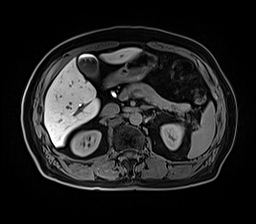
Gadoxetic acid (Gd-EOB-DTPA) enhanced liver MRI, hepatobiliary phase, axial image.
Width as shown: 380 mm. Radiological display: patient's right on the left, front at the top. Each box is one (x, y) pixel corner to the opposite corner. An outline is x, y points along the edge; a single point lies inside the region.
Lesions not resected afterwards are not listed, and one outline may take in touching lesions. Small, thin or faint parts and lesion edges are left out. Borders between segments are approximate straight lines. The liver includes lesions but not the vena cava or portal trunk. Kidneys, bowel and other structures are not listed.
The liver is seen at (44, 59) to (98, 146) and (101, 48) to (140, 63). Spleen: outline 210,102 212,103 214,112 214,130 212,137 207,146 198,155 189,157 188,152 192,145 192,136 199,129 202,122 202,115. Paraspinal musculature: (68, 160) to (126, 179) and (135, 163) to (144, 172) and (142, 159) to (191, 178).
This slice passes through no resected lesion.